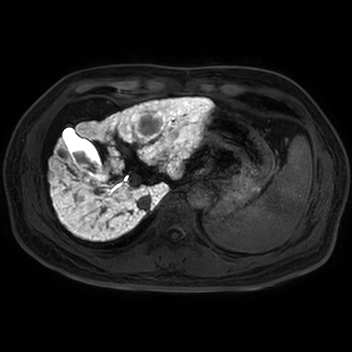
Hepatobiliary-phase MRI of the liver with Gd-EOB-DTPA, axial slice.
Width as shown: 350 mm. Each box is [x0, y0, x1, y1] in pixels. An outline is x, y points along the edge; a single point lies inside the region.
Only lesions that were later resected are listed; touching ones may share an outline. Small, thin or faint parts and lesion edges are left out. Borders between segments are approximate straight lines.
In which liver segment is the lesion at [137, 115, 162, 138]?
Segment III.
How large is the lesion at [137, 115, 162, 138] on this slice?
About 28 mm.
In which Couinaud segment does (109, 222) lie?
Segment VII.
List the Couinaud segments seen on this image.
Segments I, III, IV, VII and VIII.
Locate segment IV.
Outline 114,114 116,114 118,131 112,134 110,140 102,141 98,139 97,141 81,136 74,127 82,122 101,122 and outline 111,148 112,148 117,153 117,157 122,162 122,166 121,168 117,171 109,167 109,160 111,156 110,149.
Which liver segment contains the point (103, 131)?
Segment IV.
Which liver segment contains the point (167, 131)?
Segment III.